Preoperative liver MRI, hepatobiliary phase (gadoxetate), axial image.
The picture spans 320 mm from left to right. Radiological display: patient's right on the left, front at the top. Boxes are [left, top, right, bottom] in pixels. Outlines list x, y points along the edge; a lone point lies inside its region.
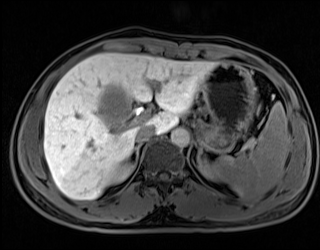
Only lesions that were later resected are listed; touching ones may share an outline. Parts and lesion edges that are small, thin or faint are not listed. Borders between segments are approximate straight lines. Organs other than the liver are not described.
{"segment I": "(163, 121)", "segment III": "(180, 79)", "segment IV": "(133, 72)", "segment V": "(88, 104)", "segment VI": "(81, 169)", "lesion": "[96, 82, 131, 128]; lying in segment V; longest diameter 48 mm here; darker than the surrounding parenchyma"}